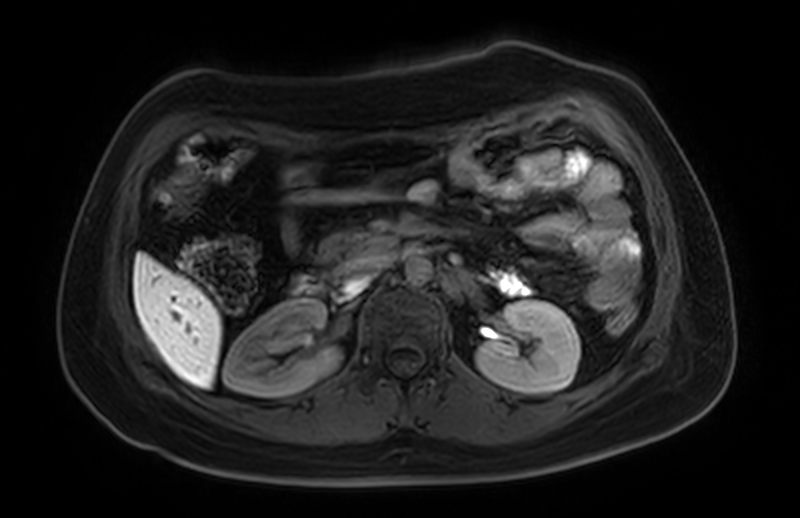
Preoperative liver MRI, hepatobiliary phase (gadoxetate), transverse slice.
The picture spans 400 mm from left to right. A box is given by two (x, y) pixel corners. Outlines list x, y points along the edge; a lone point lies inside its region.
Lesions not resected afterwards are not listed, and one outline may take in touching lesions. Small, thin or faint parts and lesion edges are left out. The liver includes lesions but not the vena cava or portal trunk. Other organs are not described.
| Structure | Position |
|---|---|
| liver | (134, 254)-(219, 387) |
| right back muscle group (paraspinal) | (240, 388)-(399, 443) |
| left back muscle group (paraspinal) | (412, 382)-(567, 445) |
No resected lesion lies on this slice.